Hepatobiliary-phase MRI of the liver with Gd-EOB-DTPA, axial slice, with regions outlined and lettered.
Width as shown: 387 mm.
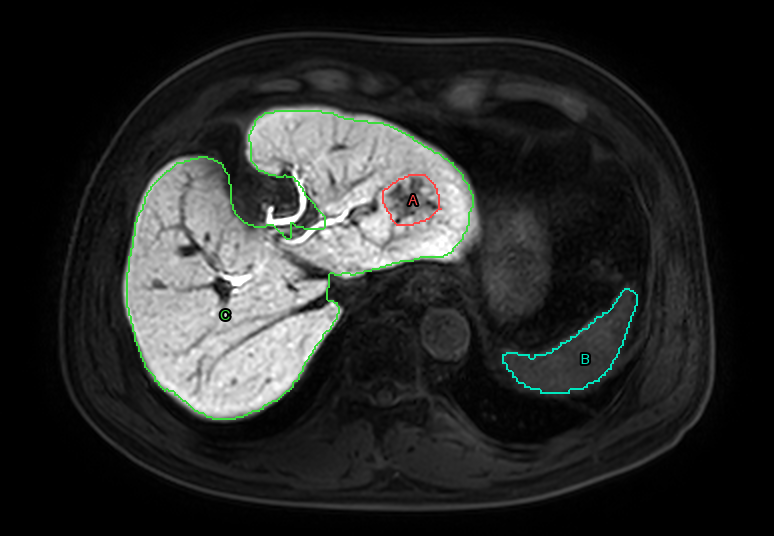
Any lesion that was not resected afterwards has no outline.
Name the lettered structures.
A: lesion (later resected)
B: spleen
C: liver